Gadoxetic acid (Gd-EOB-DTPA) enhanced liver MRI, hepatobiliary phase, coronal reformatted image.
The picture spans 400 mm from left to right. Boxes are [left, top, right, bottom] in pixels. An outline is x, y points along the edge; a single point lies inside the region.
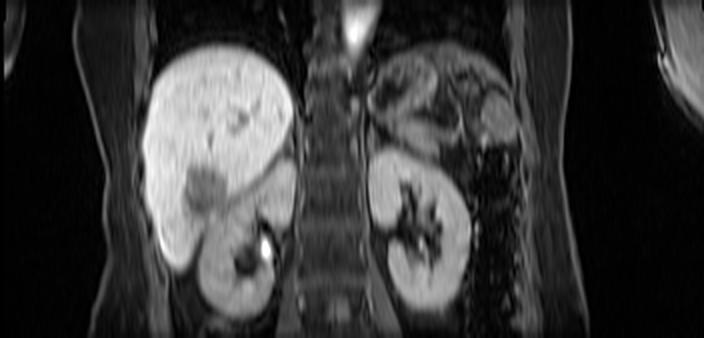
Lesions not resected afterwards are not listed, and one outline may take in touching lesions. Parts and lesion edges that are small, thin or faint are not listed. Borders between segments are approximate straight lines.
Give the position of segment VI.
Outline 144,132 285,132 283,146 265,172 209,217 191,262 180,274 173,274 162,257 144,204 142,175 146,165 140,146.
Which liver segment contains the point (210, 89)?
Segment VII.
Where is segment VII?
Outline 192,48 251,48 253,53 258,53 265,63 271,64 291,96 295,107 291,130 144,131 144,117 154,80 160,77 161,69 166,69 175,58 190,53.
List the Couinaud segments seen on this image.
Segments VI and VII.
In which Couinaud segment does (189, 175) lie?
Segment VI.